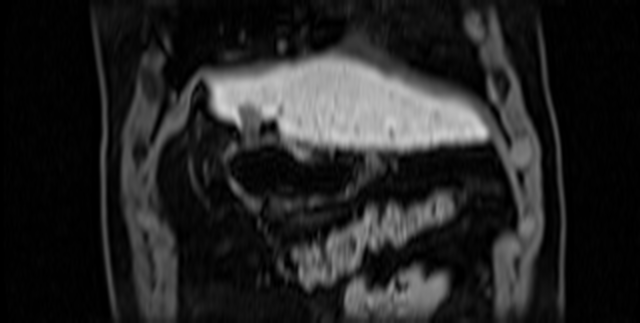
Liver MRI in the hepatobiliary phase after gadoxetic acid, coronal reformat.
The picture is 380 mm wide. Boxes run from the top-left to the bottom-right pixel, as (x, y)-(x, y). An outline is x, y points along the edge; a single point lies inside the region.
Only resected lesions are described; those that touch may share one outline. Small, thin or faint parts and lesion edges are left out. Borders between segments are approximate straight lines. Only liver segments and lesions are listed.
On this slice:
- Segment II: outline (326, 56) (347, 56) (349, 61) (361, 61) (363, 66) (373, 66) (381, 76) (394, 76) (405, 86) (416, 86) (429, 96) (440, 96) (443, 101) (460, 101) (473, 115) (284, 115) (318, 79)
- Segment III: outline (278, 116) (476, 116) (485, 134) (482, 140) (441, 140) (439, 145) (429, 145) (427, 150) (398, 150) (396, 145) (316, 145) (314, 140) (285, 140)
- Segment IV: outline (316, 56) (325, 56) (323, 69) (283, 115) (261, 120) (254, 130) (243, 130) (234, 120) (216, 114) (212, 82) (217, 76) (256, 76) (272, 66) (294, 66) (296, 61) (314, 61)
This slice passes through no resected lesion.